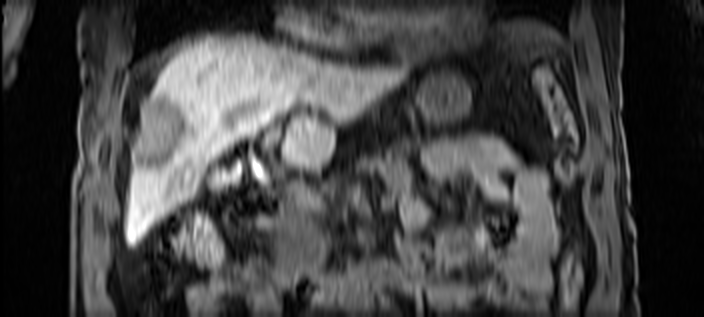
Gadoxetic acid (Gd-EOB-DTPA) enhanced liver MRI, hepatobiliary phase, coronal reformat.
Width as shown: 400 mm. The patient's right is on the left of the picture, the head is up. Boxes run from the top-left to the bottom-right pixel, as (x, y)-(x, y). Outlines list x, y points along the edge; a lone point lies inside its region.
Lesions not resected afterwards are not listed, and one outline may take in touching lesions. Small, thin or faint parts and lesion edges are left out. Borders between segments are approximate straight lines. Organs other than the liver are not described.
Segment I is seen at (282, 111)-(335, 168). Segment II is seen at (306, 63)-(405, 110). Segment III occupies outline (316, 111) (359, 111) (359, 114) (351, 115) (348, 121) (336, 121) (334, 126) (329, 126) (324, 117) (317, 115). Segment IV is seen at (240, 37)-(315, 136). Segment V: outline (137, 142) (233, 143) (233, 151) (211, 157) (199, 175) (195, 194) (167, 210) (164, 216) (158, 216) (136, 242) (129, 242) (126, 228) (132, 149). Segment VIII is seen at (138, 37)-(239, 142). Hepatic lesion: (134, 95)-(187, 173), located in segment VIII, partly also segment V, 49 mm across on this slice, hypointense to the surrounding liver.